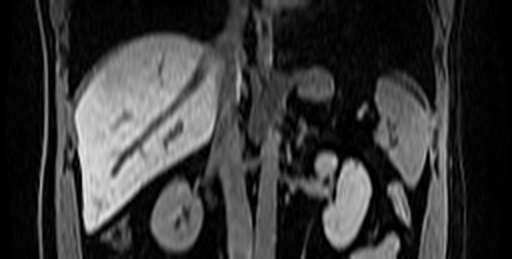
Gd-EOB-DTPA MRI, hepatobiliary phase, before liver resection, coronal reconstruction from the axial series.
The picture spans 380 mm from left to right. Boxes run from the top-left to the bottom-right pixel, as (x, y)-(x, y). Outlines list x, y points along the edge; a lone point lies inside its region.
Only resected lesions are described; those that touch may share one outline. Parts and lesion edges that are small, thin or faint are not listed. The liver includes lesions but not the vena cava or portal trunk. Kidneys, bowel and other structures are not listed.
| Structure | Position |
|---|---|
| liver | (76, 32)-(219, 230) |
| spleen | (374, 77)-(429, 189) |